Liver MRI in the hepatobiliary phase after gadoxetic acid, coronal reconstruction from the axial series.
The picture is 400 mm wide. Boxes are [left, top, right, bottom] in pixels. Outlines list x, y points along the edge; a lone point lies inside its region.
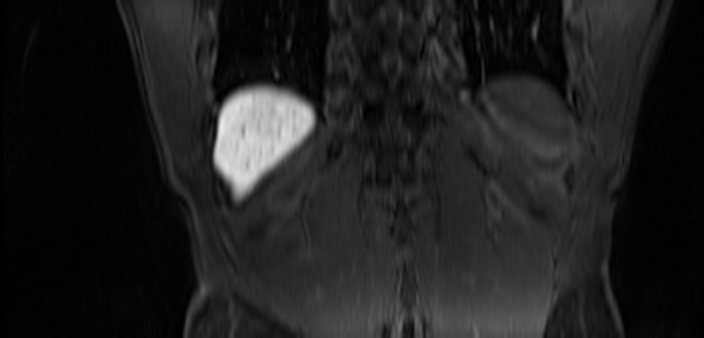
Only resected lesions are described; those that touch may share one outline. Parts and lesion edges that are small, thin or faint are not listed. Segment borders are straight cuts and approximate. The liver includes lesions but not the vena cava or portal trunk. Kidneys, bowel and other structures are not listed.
{"liver": "[214, 85, 313, 194]", "spleen": "[498, 79, 555, 126]"}
This slice passes through no resected lesion.